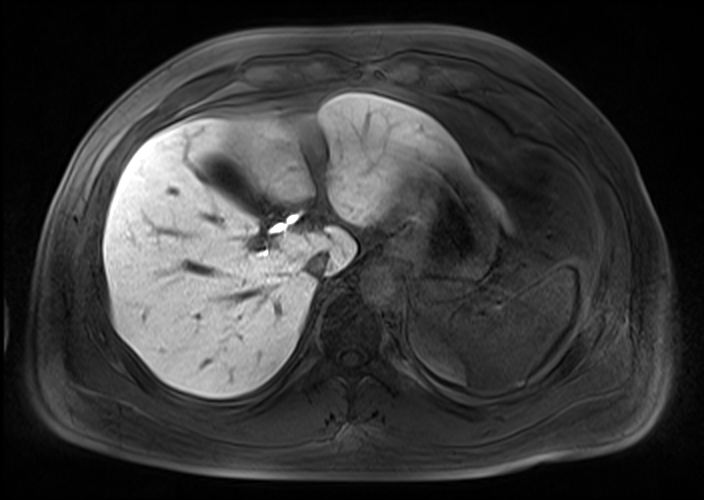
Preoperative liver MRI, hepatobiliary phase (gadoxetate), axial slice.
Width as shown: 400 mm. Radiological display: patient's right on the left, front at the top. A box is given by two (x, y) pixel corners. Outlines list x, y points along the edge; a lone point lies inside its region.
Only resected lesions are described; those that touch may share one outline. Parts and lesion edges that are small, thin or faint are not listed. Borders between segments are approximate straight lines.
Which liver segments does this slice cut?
Segments I, III, IV, VII and VIII.
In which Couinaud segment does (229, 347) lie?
Segment VII.
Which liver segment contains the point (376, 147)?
Segment III.